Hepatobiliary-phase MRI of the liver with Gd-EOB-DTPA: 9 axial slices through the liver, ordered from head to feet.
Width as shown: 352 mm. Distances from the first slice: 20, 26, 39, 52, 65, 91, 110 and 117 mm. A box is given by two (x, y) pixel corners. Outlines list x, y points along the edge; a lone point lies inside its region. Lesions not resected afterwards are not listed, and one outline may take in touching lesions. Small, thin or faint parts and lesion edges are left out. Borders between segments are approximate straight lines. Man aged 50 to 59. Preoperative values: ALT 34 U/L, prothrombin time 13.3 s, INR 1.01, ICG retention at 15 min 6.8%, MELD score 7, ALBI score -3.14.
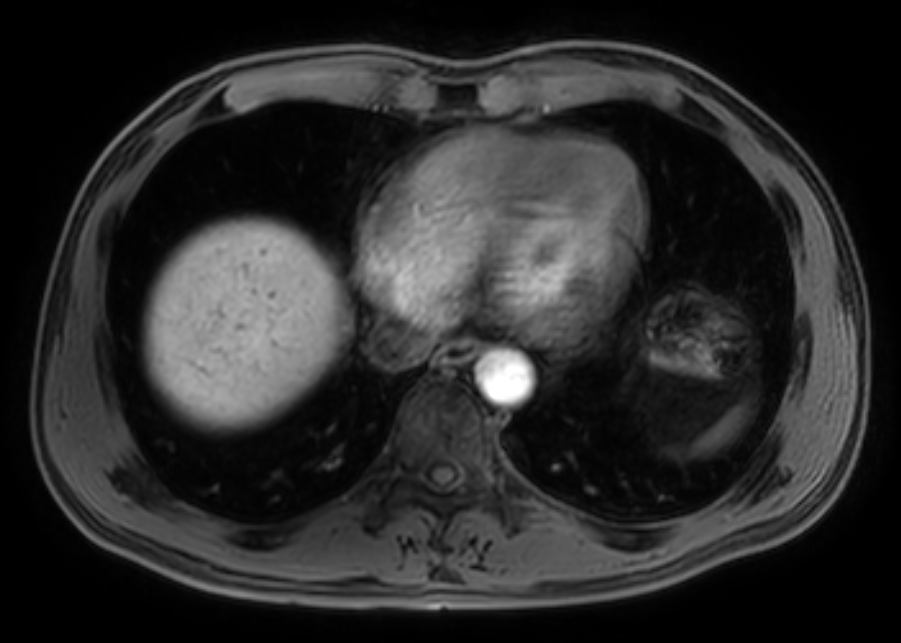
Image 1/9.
Seen here: segments IV, VII and VIII.
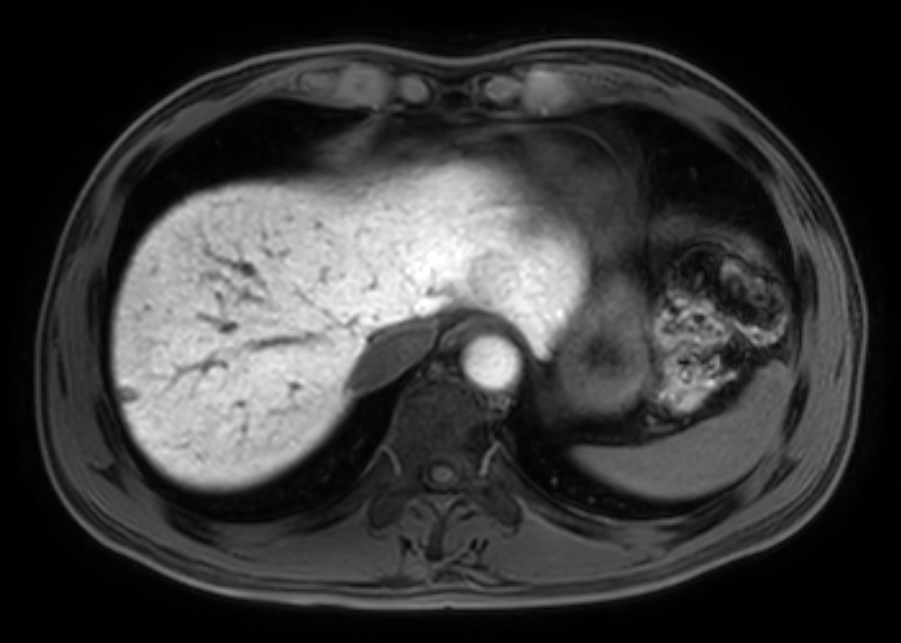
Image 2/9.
Seen here: segments II, IV, VII and VIII. Hepatic lesion at (467, 254)-(518, 302), located in segment II, 20 mm across on this slice.
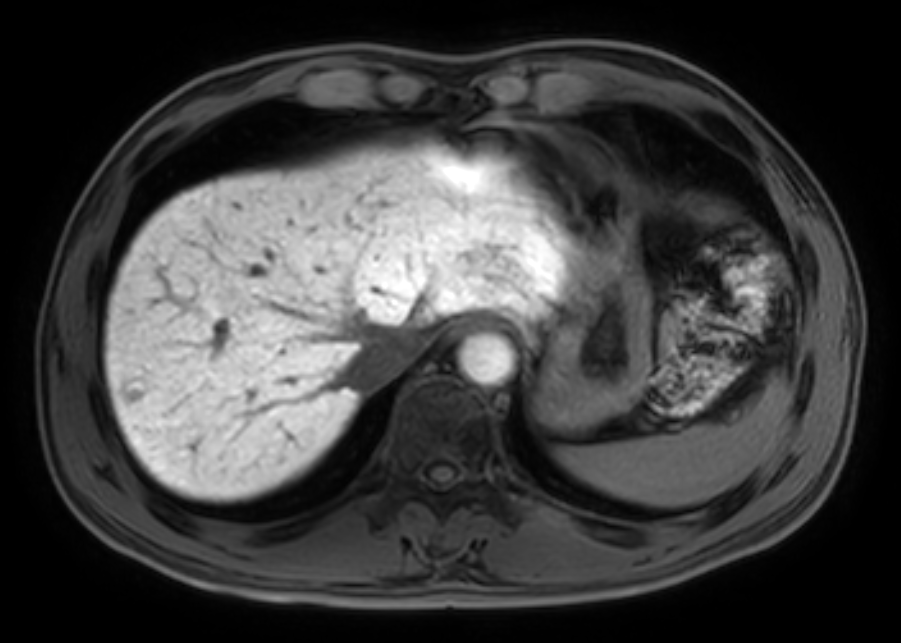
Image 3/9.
Seen here: segments II, IV, VII and VIII. Hepatic lesion at (458, 248)-(530, 296), in segment II, longest diameter 30 mm here.
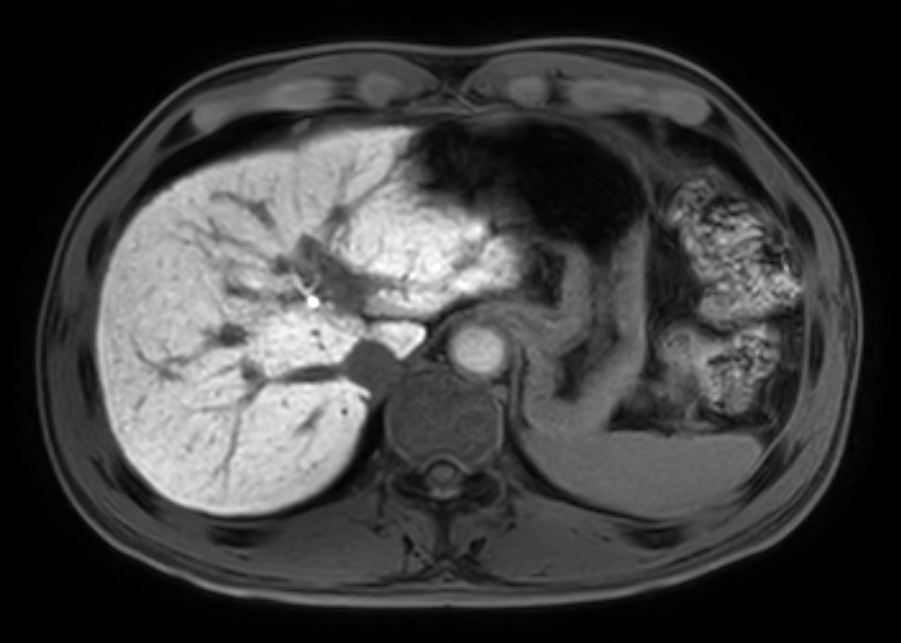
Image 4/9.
Seen here: segments I, II, IV, VII and VIII.
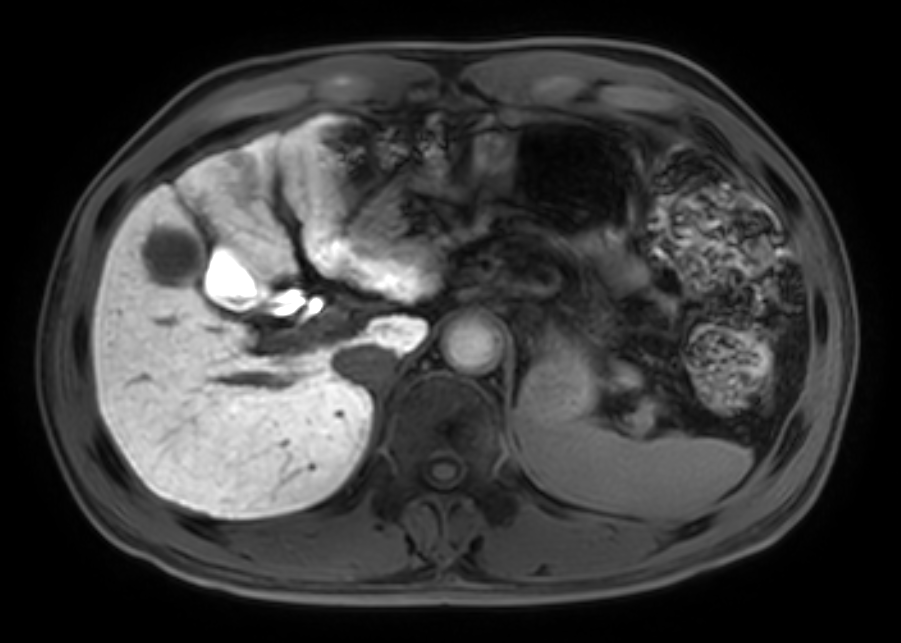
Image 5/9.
Seen here: segments I, III, IV, V and VI.
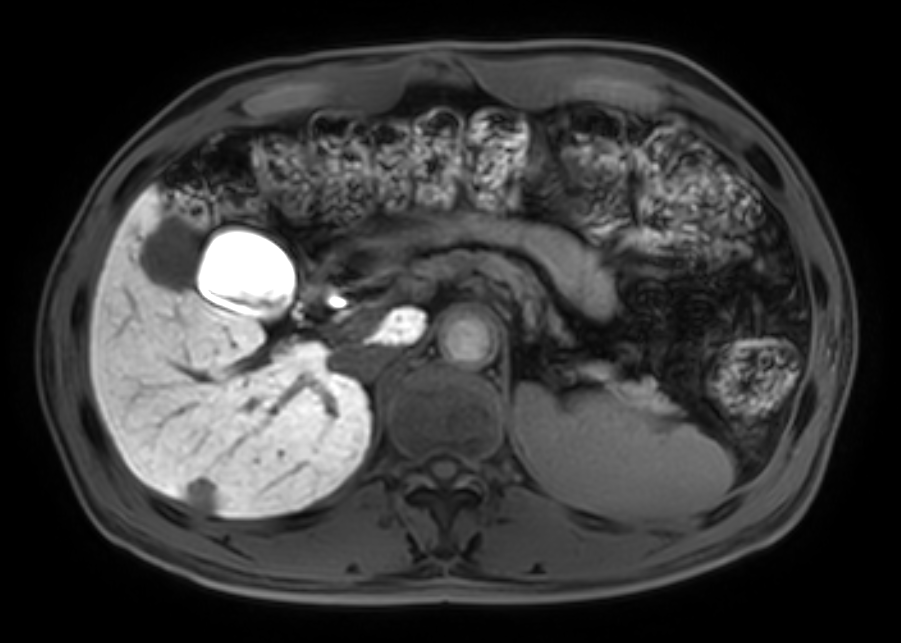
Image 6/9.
Seen here: segments I, IV, V and VI.
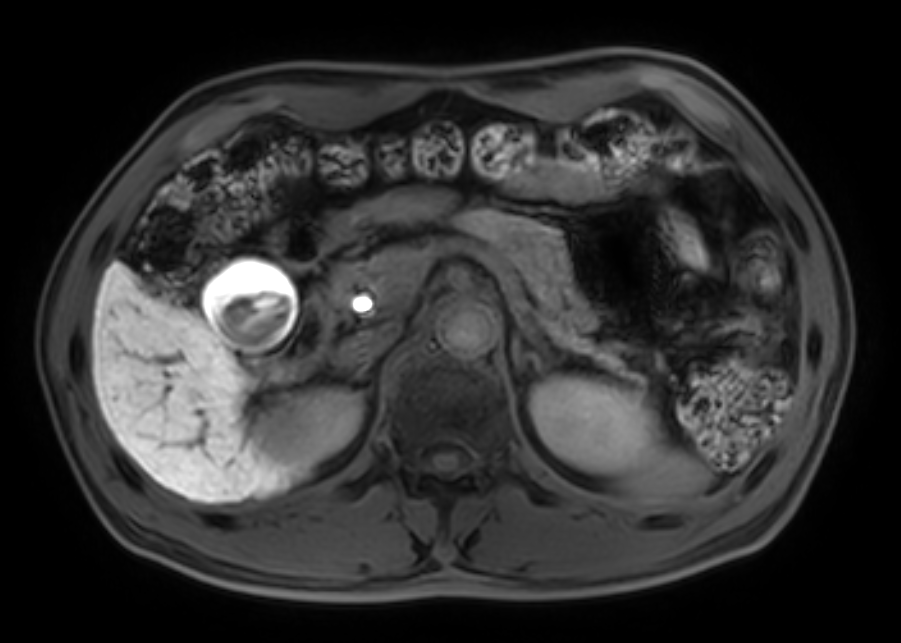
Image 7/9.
Seen here: segments V and VI.
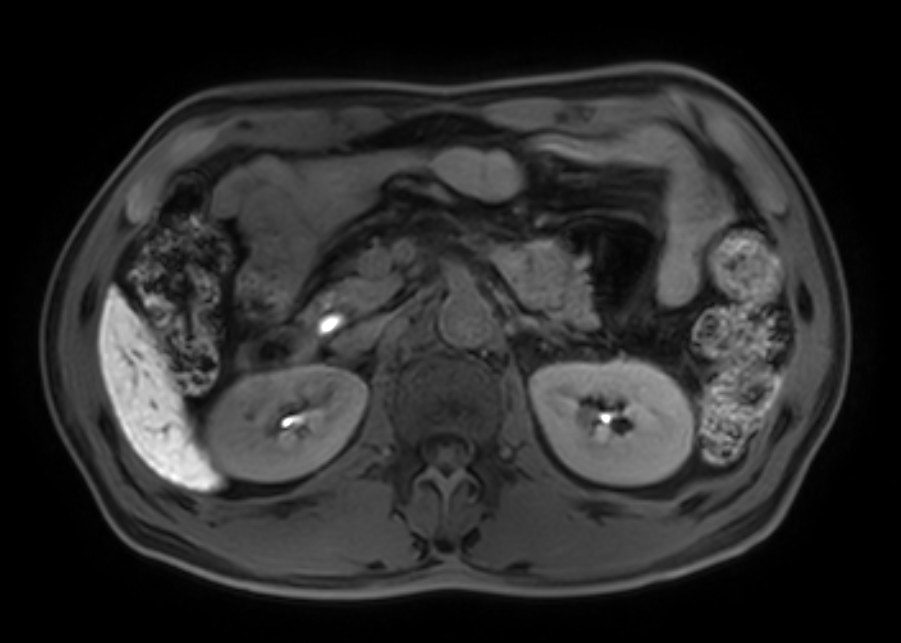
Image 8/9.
Seen here: the liver.
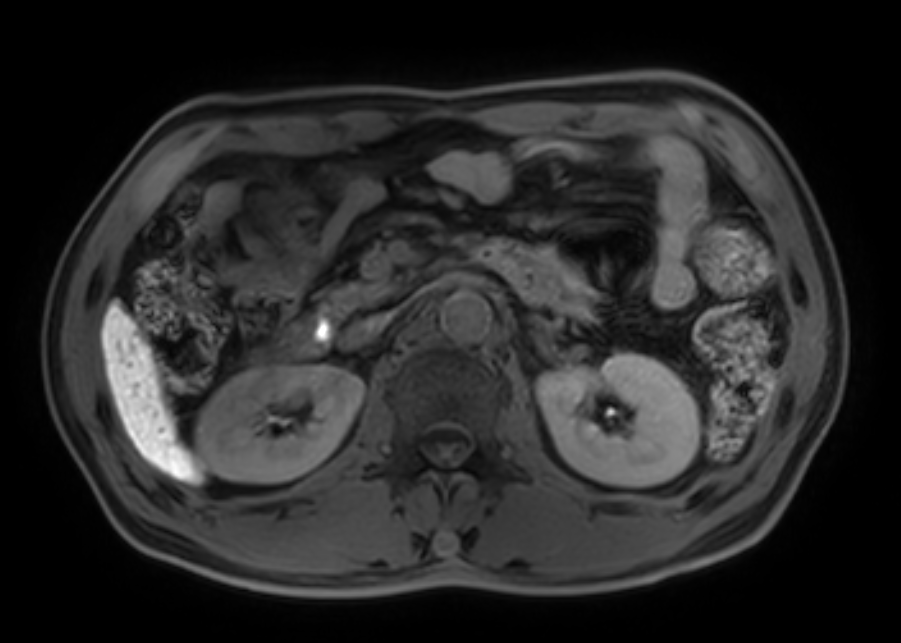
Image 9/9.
Seen here: the liver.
Overall: hepatic lesion in segment II, up to 30 mm across; later resected. Pathology after resection: hepatocellular carcinoma. Pathology of the surrounding liver: fibrosis or cirrhosis.
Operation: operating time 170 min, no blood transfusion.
Outcome: no grade B/C post-hepatectomy liver failure.